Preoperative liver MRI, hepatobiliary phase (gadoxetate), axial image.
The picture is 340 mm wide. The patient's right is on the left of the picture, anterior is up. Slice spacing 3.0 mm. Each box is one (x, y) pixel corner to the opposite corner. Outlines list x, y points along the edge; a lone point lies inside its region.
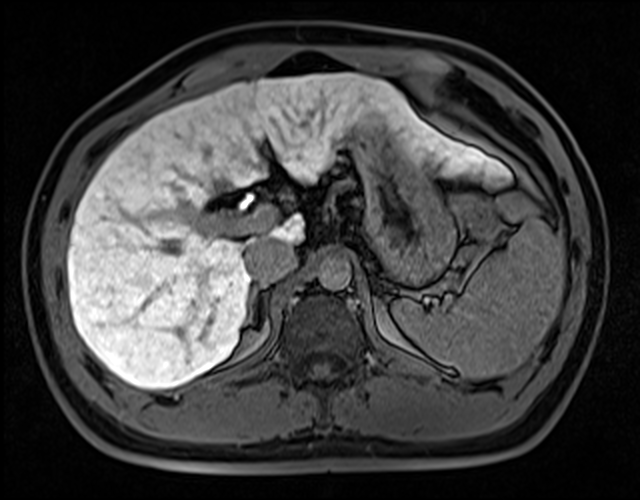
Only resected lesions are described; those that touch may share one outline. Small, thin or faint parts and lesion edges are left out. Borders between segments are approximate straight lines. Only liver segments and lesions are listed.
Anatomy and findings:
- Segment I: (292, 230)
- Segment III: (304, 114)
- Segment IV: (224, 129)
- Segment V: (147, 193)
- Segment VI: (157, 317)